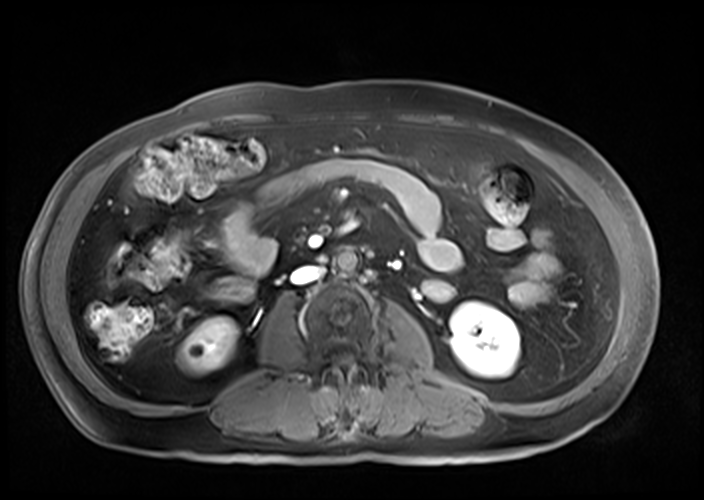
Liver MRI in the hepatobiliary phase after gadoxetic acid, axial slice.
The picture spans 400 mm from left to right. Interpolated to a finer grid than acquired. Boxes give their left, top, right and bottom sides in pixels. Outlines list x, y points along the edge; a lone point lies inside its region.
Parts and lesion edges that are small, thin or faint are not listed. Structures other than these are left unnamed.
The right paraspinal muscle group (erector spinae) occupies outline (278, 378) (287, 378) (288, 384) (303, 382) (312, 392) (322, 386) (331, 386) (335, 390) (333, 419) (320, 423) (315, 435) (305, 437) (284, 435) (275, 429) (228, 431) (212, 423) (212, 412) (228, 396) (265, 388) (270, 380). The left paraspinal muscle group (erector spinae) lies at outline (388, 376) (411, 376) (424, 386) (447, 388) (473, 402) (481, 410) (481, 421) (459, 437) (426, 433) (423, 423) (414, 423) (399, 433) (378, 433) (360, 419) (356, 394) (360, 386) (383, 388).